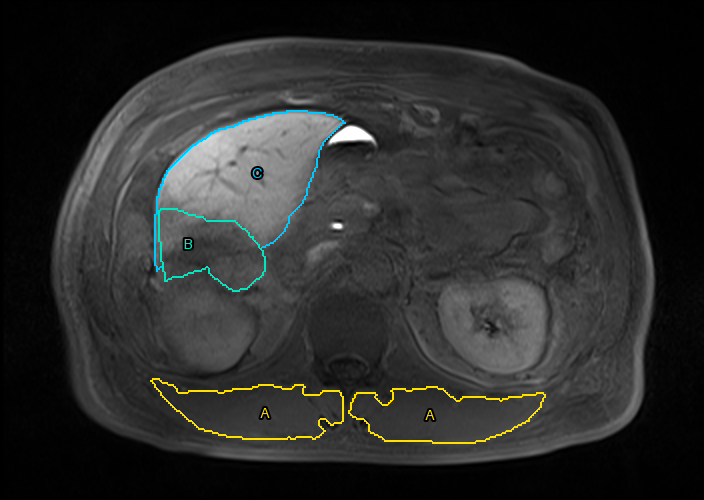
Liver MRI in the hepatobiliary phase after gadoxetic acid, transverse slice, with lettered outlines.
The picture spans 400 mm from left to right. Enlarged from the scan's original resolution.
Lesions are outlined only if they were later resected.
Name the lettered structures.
A: paraspinal muscle group
B: liver lesion (later resected)
C: liver